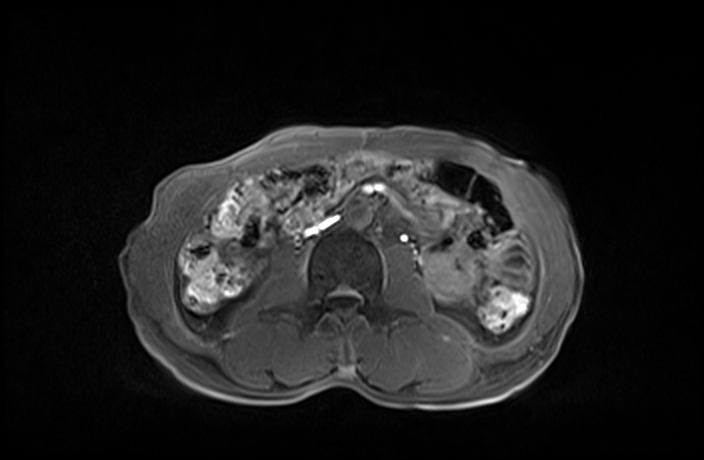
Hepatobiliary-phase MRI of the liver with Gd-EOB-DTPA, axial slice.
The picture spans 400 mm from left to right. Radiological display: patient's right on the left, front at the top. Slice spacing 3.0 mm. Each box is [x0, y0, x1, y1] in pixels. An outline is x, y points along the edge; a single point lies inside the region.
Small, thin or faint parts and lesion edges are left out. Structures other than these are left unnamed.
{"right paraspinal muscle group (erector spinae)": "(253, 356)", "left paraspinal muscle group (erector spinae)": "outline 402,326 421,328 459,346 469,362 465,375 443,387 418,387 413,377 393,387 368,383 358,373 362,356 358,353 356,336 362,332 383,332 387,336"}